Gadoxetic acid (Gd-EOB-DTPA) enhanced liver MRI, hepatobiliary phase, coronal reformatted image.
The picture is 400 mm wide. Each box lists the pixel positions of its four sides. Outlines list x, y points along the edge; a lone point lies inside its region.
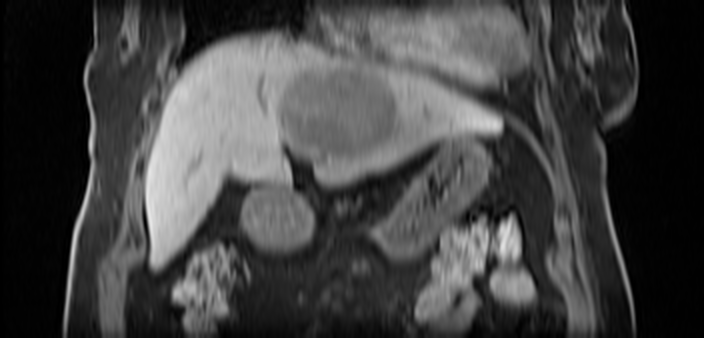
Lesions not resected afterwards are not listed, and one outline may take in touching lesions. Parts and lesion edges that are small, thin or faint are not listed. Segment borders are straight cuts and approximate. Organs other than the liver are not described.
S2: (373, 109). S3 is seen at (332, 168). S4 is seen at (284, 87). S5 lies at (180, 187). S8 lies at (191, 122). The lesion is seen at left=276, top=63, right=395, bottom=157, located in S2, extending into S4, 69 mm across on this slice, hypointense relative to the liver.